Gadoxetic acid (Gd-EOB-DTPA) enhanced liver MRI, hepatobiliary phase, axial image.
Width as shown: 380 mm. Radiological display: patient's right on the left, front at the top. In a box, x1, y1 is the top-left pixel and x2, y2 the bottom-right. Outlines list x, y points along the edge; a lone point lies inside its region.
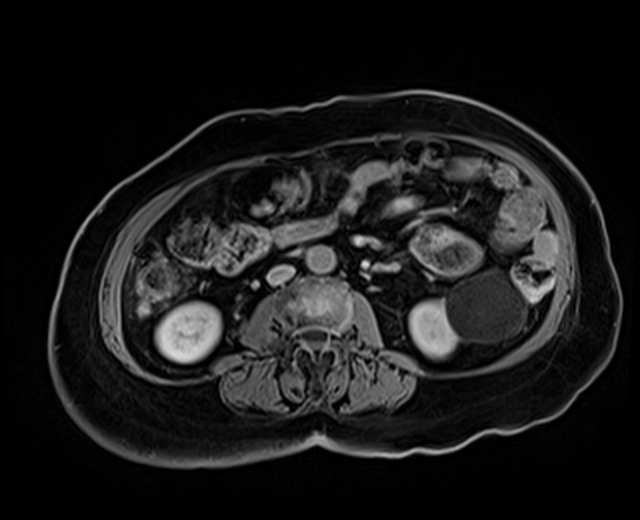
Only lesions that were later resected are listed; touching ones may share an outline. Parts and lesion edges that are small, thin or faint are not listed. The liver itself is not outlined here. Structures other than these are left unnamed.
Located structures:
- Right back muscle group (paraspinal): outline 270,358 276,380 281,380 286,368 292,366 303,372 301,399 281,394 281,401 289,406 287,413 268,411 253,401 238,407 222,397 220,382 228,374 249,374 258,362
- Left back muscle group (paraspinal): outline 358,360 374,368 385,366 388,372 400,376 413,376 415,387 411,395 393,407 370,405 342,413 340,404 347,402 350,394 346,391 339,399 330,401 326,376 334,366 351,366